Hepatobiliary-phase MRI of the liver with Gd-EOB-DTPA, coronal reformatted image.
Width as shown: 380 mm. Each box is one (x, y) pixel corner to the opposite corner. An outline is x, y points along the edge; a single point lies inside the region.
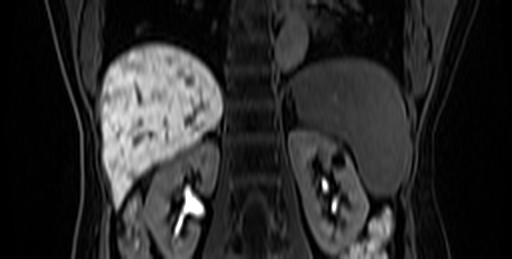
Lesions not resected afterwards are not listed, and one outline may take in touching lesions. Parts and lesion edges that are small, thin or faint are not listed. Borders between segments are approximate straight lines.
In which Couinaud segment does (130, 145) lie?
Segment VI.
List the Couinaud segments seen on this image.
Segments VI and VII.
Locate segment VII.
(104, 41) to (221, 119).
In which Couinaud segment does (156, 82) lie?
Segment VII.
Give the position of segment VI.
Outline 104,119 216,119 217,122 208,131 202,131 199,138 188,147 181,147 167,159 151,163 144,172 134,176 123,200 115,205 112,182 104,163.